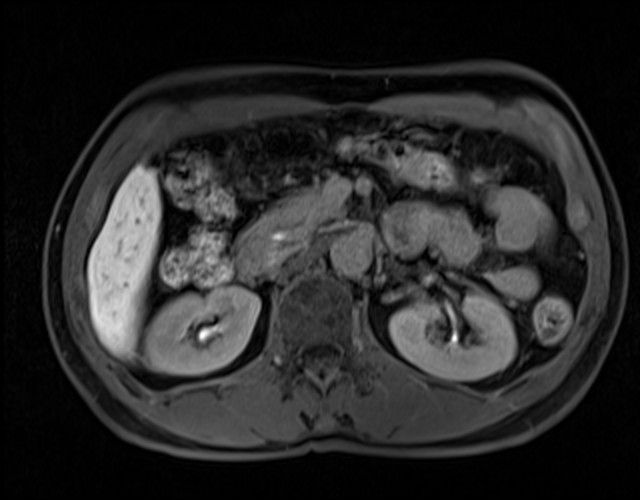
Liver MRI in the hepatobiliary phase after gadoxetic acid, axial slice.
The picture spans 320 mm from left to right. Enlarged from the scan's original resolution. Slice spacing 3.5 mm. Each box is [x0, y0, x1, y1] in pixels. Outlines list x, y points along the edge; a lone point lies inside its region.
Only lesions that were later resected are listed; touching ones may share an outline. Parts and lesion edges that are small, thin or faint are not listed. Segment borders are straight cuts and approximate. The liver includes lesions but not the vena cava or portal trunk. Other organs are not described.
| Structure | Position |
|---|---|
| liver | [88, 160, 163, 359] |
| right paraspinal muscle group | [170, 382, 321, 445] |
| left paraspinal muscle group | [334, 378, 483, 441] |
No lesion that was later resected is cut by this slice.